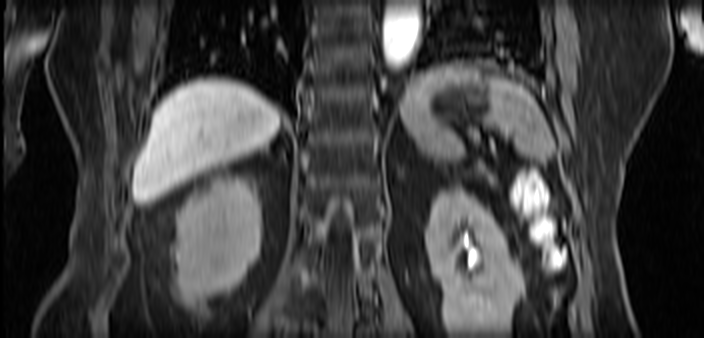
Gadoxetic acid (Gd-EOB-DTPA) enhanced liver MRI, hepatobiliary phase, coronal reformatted image.
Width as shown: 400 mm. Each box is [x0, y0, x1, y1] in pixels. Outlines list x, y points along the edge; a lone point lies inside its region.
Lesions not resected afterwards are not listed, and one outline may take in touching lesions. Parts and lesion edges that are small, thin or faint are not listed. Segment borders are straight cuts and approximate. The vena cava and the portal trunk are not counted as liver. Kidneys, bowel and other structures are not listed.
{"liver": "[132, 79, 279, 205]", "spleen": "outline 408,85 437,85 423,101 427,120 433,132 448,132 461,143 463,157 430,157 418,146 412,128 404,125 402,114 and box [494, 85, 553, 157]"}